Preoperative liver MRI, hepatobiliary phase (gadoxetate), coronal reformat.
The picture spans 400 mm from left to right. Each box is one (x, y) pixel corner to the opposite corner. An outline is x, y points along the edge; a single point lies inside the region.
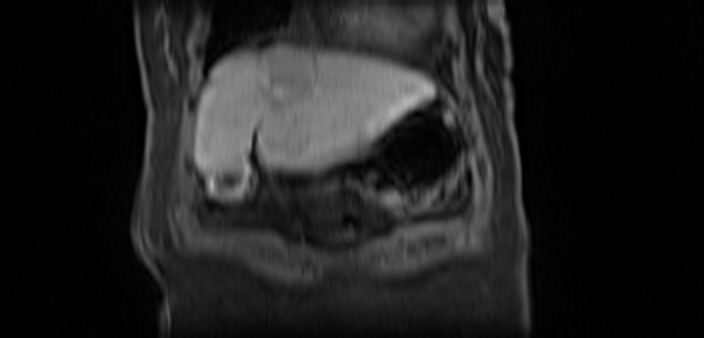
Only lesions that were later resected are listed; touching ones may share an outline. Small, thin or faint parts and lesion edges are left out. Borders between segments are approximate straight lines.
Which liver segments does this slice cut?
Segments II, III and IV.
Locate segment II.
Outline 304,58 360,58 363,63 378,63 381,69 412,69 427,85 435,85 435,88 431,98 425,99 422,105 285,105.
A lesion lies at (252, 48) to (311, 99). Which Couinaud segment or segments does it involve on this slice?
Segment IV with extension into segment II.
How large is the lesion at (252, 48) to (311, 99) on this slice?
About 34 mm.
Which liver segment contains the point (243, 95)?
Segment IV.